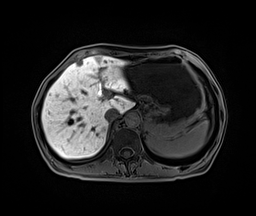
Hepatobiliary-phase MRI of the liver with Gd-EOB-DTPA, axial image.
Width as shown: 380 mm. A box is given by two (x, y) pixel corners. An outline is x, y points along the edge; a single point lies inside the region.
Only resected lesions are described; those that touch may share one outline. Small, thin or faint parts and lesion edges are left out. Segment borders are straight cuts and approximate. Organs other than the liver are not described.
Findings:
- Segment I: (121, 104)
- Segment III: (113, 79)
- Segment IV: (88, 72)
- Segment VII: (81, 138)
- Segment VIII: (66, 100)
No lesion that was later resected is cut by this slice.